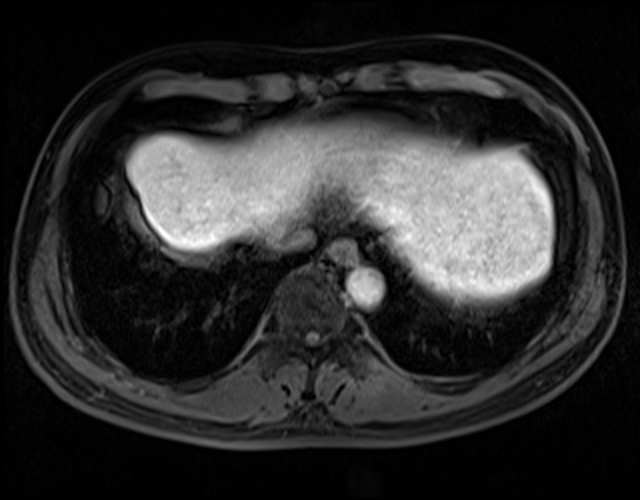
Liver MRI in the hepatobiliary phase after gadoxetic acid, transverse slice.
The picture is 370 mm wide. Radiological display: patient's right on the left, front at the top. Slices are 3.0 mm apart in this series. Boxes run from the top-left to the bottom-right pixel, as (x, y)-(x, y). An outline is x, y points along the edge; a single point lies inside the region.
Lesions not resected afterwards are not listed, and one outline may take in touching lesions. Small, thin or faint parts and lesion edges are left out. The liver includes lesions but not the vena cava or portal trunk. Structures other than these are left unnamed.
The liver is seen at (128, 126)-(551, 295).